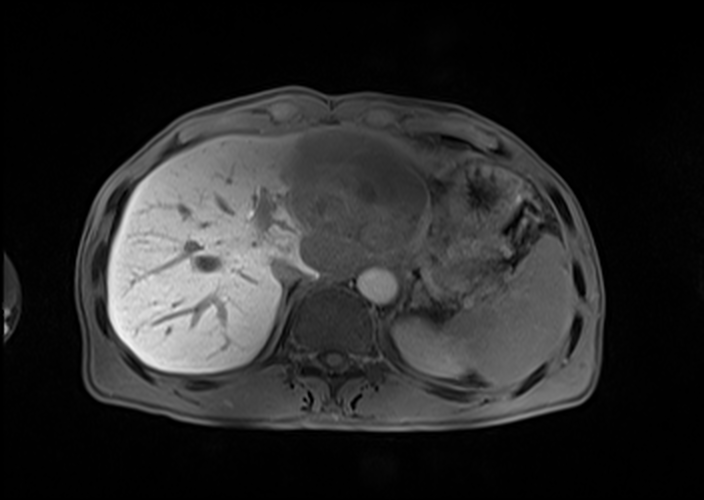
Liver MRI in the hepatobiliary phase after gadoxetic acid, axial slice.
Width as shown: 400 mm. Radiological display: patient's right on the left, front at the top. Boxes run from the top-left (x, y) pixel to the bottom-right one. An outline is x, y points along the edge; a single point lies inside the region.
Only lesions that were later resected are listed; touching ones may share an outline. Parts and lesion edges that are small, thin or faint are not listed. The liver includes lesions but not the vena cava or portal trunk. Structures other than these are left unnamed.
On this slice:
- Liver: outline 320,126 383,136 417,166 431,194 429,225 417,249 405,263 366,265 339,281 324,281 319,271 306,275 278,257 273,270 281,284 277,309 251,361 221,371 158,371 144,365 108,319 112,240 134,188 160,164 177,160 204,140
- Spleen: outline 546,238 561,242 567,280 567,313 561,331 553,347 523,373 505,381 484,377 462,342 448,331 448,324 466,314 487,314 514,287 534,246
- Hepatic lesion: outline 328,128 353,128 405,152 431,194 431,209 407,255 376,259 339,281 324,281 315,267 300,261 298,246 304,230 284,205 288,190 278,177 282,160 294,153 304,134; 90 mm across on this slice; hypointense relative to the liver